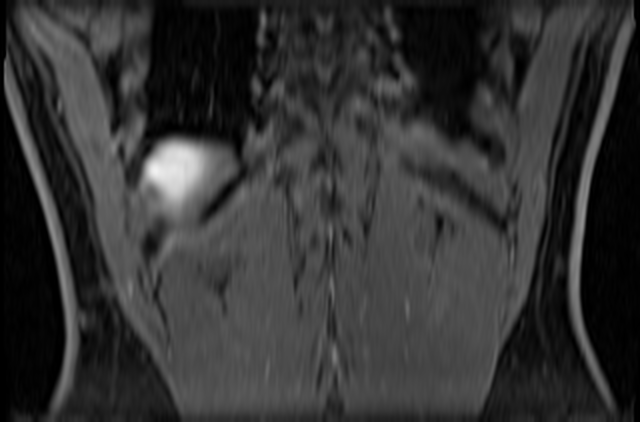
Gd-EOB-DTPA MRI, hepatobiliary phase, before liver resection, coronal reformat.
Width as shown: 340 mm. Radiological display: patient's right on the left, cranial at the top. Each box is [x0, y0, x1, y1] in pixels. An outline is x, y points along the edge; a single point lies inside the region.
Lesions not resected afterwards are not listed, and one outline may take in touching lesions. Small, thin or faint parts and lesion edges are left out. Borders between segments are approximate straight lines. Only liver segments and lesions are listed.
Segment VII lies at (175, 170).
No lesion that was later resected is cut by this slice.